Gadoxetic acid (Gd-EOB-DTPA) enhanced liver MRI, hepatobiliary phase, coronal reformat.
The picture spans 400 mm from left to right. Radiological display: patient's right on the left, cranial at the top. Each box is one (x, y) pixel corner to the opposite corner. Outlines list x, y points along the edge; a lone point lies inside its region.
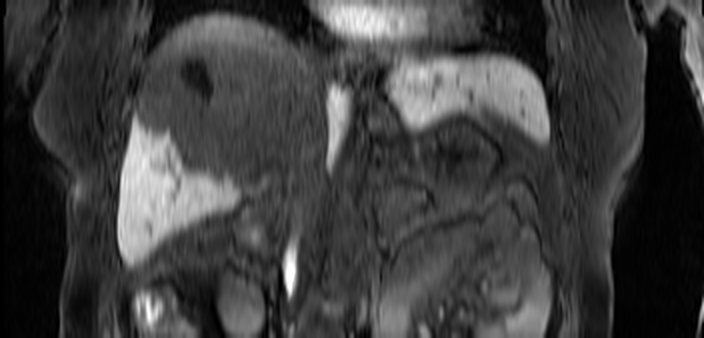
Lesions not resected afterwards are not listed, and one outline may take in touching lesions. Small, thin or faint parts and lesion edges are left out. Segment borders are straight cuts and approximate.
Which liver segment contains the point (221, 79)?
Segment VII (right posterior section, superior).
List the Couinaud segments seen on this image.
Segments I, II, VI and VII.
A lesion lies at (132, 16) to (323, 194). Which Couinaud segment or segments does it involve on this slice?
Segment VII, partly also segment VI.
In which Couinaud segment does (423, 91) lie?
Segment II (left lateral section, superior).
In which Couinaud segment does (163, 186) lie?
Segment VI (right posterior section, inferior).
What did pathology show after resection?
Hepatic hemangioma.